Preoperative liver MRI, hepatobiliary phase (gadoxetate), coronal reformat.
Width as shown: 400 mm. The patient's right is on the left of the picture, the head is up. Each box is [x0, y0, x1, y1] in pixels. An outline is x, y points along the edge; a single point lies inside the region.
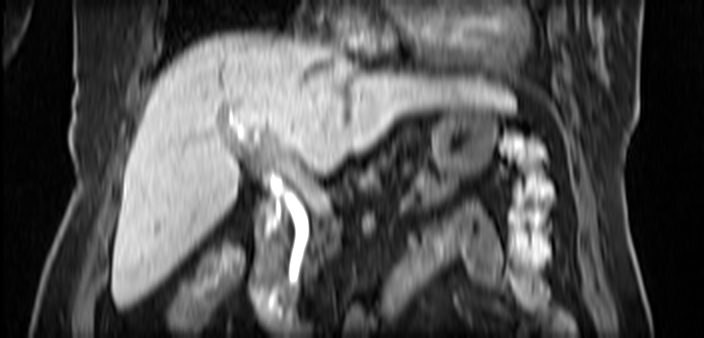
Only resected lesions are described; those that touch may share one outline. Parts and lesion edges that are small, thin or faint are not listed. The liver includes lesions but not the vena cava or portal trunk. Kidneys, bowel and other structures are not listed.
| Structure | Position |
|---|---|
| liver | outline 215,37 318,42 323,63 342,63 357,74 484,79 510,90 515,109 427,105 403,110 370,147 362,152 350,147 332,173 317,173 290,147 235,152 239,183 231,209 168,279 126,311 117,311 112,254 138,122 168,64 |